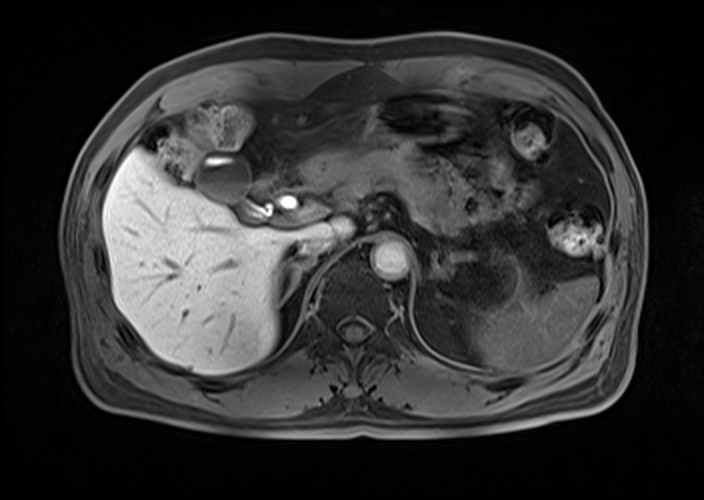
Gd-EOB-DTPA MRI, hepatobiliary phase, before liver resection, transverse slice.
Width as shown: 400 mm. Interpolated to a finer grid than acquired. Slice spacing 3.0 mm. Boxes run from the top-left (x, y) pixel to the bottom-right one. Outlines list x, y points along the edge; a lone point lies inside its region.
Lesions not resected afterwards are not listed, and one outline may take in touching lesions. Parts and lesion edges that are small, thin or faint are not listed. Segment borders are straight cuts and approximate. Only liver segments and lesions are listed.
Segment I (caudate lobe) lies at outline 334,216 351,218 355,226 355,233 347,239 334,239 333,241 331,239 296,239 296,230 320,222 329,222. Segment V (right anterior section, inferior) is seen at outline 132,148 145,150 176,184 227,206 240,224 295,232 293,243 283,250 279,259 110,271 106,238 102,233 102,208 112,178. Segment VI (right posterior section, inferior) occupies outline 262,260 279,260 275,347 261,361 225,375 198,375 156,355 118,309 112,295 112,272.
No resected lesion lies on this slice.